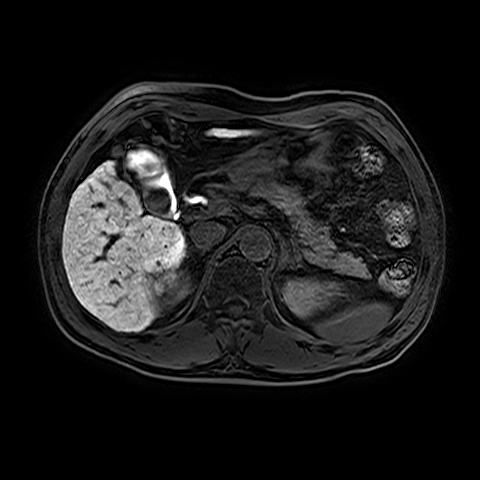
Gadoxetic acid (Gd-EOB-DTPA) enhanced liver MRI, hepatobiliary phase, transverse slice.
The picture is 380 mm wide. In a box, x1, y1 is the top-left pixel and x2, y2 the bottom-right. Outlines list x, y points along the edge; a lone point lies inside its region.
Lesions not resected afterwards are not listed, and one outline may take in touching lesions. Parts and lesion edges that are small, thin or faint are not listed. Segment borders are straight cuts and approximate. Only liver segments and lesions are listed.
Couinaud segment III is seen at outline 212,129 249,130 254,132 250,134 245,134 244,135 238,135 237,136 233,136 232,137 228,137 227,136 217,136 213,134 210,134 209,132. Couinaud segment V occupies outline 108,161 113,164 115,177 134,192 141,209 141,216 149,216 174,225 181,235 181,241 63,258 63,233 72,195 99,166. Couinaud segment VI occupies outline 180,242 181,255 177,264 172,269 171,275 163,279 161,287 153,295 154,316 139,330 117,330 89,311 75,295 63,260.
This slice passes through no resected lesion.